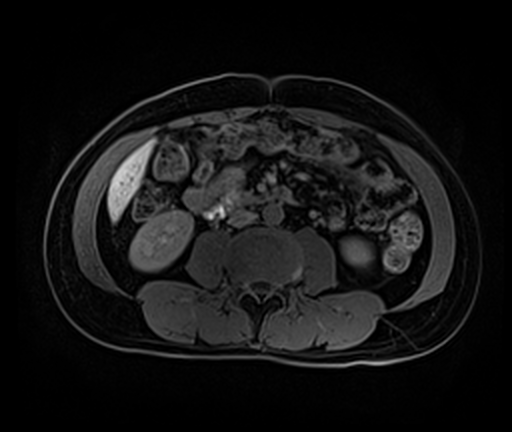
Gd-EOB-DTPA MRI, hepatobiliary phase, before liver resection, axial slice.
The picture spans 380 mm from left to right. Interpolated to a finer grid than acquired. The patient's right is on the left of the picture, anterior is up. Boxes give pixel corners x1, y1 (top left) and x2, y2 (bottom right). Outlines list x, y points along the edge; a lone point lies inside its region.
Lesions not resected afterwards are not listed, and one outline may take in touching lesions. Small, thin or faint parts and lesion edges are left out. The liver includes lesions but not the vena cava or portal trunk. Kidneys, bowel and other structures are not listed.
{"liver": "outline 148,142 151,142 151,149 143,173 139,178 139,183 135,191 129,196 117,219 112,219 108,209 108,196 110,195 112,178 118,168 138,148", "right back muscle group (paraspinal)": "outline 152,298 205,304 222,314 231,314 239,306 249,314 251,335 245,339 221,343 210,343 197,333 191,343 166,341 156,335 142,311 142,304", "left back muscle group (paraspinal)": "outline 300,300 309,300 332,310 365,312 375,320 375,329 367,339 351,347 324,349 321,343 310,343 303,347 272,345 260,333 262,314 268,306 276,310 285,310 290,306 295,308"}
This slice passes through no resected lesion.